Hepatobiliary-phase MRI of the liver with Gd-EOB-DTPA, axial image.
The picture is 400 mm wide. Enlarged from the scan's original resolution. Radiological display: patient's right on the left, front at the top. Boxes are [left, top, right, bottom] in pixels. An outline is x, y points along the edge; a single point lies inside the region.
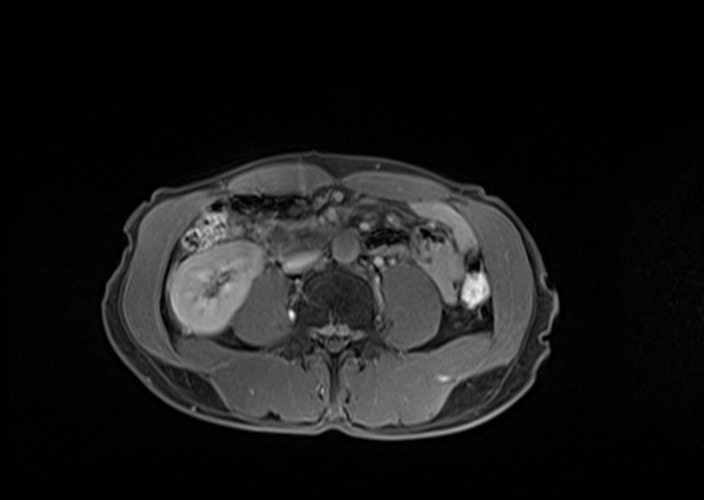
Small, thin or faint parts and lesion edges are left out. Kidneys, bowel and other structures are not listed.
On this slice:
- Right paraspinal muscle group: [216, 354, 331, 423]
- Left paraspinal muscle group: [340, 364, 447, 425]